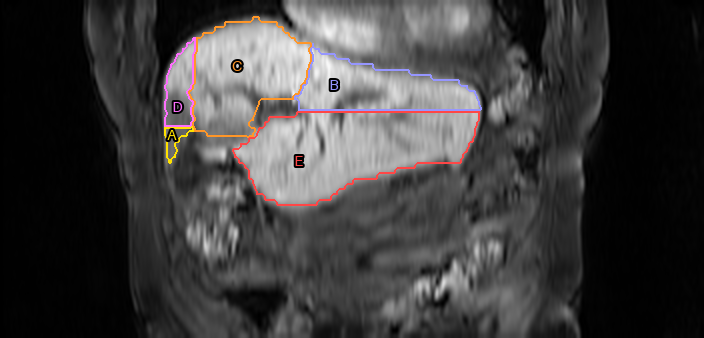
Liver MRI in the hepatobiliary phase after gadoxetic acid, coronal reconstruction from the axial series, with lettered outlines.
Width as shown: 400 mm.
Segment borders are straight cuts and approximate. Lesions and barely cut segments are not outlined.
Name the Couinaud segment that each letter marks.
A: segment V
B: segment II
C: segment IV
D: segment VIII
E: segment III